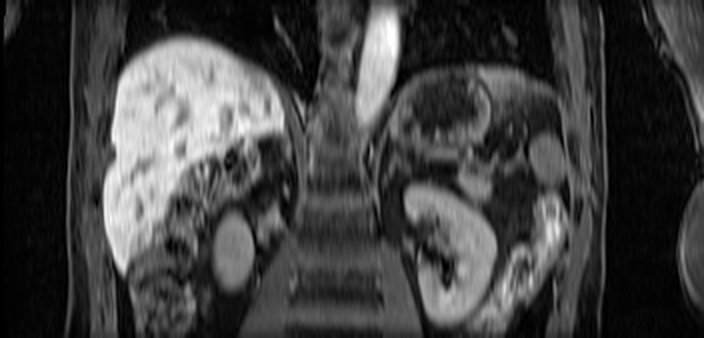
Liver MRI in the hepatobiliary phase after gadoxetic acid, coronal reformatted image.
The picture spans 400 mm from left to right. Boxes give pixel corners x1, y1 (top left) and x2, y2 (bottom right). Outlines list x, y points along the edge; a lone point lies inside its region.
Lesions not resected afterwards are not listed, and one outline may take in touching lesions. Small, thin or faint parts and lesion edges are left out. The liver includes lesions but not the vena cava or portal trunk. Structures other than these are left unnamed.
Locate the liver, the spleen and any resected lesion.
The liver occupies outline 171,37 206,37 237,58 246,58 255,69 262,69 279,91 285,130 267,131 257,138 256,147 234,142 226,152 211,152 191,163 179,175 175,194 169,196 157,228 163,236 133,260 122,278 104,230 102,204 116,85 137,53 156,48. The spleen lies at outline 541,137 554,137 559,143 561,162 558,179 543,179 538,172 530,143 538,143.